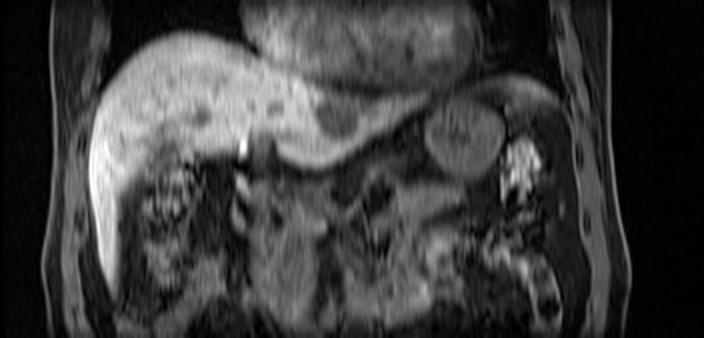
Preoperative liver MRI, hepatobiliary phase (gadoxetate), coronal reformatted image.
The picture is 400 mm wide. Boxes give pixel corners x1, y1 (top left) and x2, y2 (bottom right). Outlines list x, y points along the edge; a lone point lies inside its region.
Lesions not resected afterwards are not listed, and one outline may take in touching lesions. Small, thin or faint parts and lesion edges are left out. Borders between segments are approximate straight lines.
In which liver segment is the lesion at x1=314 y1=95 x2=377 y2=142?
Segment II.
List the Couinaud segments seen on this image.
Segments II, III, IV, V and VIII.
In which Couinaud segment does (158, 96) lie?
Segment VIII.
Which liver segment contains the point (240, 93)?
Segment IV.
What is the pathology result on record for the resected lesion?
Intrahepatic cholangiocarcinoma.